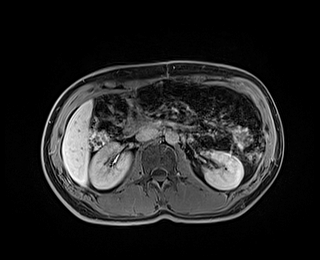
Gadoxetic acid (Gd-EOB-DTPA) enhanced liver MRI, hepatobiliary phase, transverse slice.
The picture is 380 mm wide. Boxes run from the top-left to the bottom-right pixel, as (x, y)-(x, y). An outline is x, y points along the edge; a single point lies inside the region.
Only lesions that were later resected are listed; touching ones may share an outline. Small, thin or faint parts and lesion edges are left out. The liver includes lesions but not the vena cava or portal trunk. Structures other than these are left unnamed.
The liver lies at outline (90, 99) (92, 100) (92, 107) (87, 125) (87, 185) (82, 185) (73, 179) (65, 165) (63, 159) (63, 141) (70, 119) (79, 107). The right paraspinal muscle group (erector spinae) is seen at outline (135, 186) (141, 187) (145, 192) (149, 188) (154, 189) (157, 192) (156, 204) (153, 211) (150, 213) (114, 213) (100, 206) (97, 200) (98, 197) (120, 194). The left paraspinal muscle group (erector spinae) lies at outline (179, 184) (189, 185) (193, 188) (205, 192) (225, 195) (226, 202) (218, 208) (204, 212) (176, 211) (168, 204) (165, 198) (165, 191) (168, 188) (175, 188).